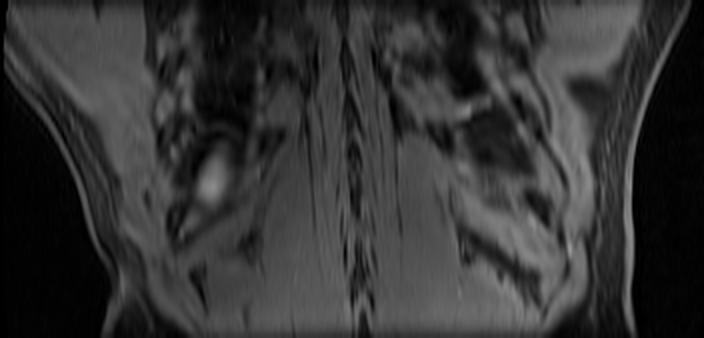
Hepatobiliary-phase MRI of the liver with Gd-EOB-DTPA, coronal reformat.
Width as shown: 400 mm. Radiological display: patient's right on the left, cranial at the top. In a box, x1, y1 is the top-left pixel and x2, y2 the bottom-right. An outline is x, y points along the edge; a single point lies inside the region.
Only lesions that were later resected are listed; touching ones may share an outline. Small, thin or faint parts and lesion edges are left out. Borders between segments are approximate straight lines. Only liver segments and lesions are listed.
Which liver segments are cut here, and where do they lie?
Segment VI lies at x1=196 y1=164 x2=231 y2=200.
This slice passes through no resected lesion.